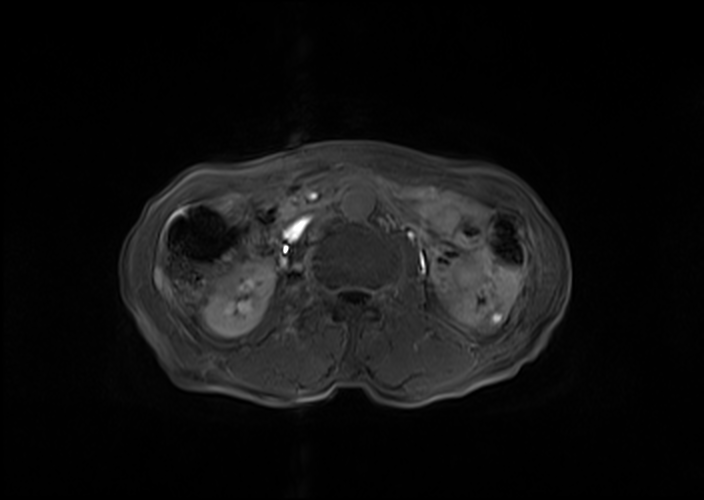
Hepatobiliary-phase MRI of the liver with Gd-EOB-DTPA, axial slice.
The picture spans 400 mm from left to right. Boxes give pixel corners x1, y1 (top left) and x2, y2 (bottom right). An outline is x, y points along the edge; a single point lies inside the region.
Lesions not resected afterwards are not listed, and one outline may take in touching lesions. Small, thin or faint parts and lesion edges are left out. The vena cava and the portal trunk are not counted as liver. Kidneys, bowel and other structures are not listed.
Findings:
- Right paraspinal muscle group (erector spinae): (303, 359)
- Left paraspinal muscle group (erector spinae): x1=360 y1=310 x2=473 y2=389